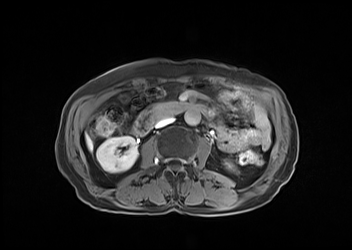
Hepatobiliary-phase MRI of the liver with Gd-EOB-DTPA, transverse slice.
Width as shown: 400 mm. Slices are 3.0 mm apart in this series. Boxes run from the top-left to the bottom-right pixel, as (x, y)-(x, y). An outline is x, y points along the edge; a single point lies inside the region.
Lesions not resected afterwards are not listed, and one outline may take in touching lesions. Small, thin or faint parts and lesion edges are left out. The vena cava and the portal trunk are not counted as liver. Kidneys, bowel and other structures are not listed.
The liver lies at outline (85, 133) (86, 133) (87, 134) (87, 135) (89, 137) (89, 138) (90, 139) (90, 140) (91, 141) (91, 143) (92, 144) (92, 151) (91, 152) (88, 150) (88, 146) (87, 145) (87, 142) (86, 141) (86, 137) (85, 136). Right paraspinal muscle group: outline (160, 178) (163, 178) (171, 187) (171, 192) (165, 197) (166, 201) (163, 204) (158, 204) (149, 199) (143, 199) (136, 204) (128, 204) (120, 201) (116, 197) (116, 192) (124, 187) (140, 187) (149, 183) (152, 179). The left paraspinal muscle group is seen at outline (187, 180) (199, 181) (203, 186) (206, 181) (210, 181) (213, 183) (215, 188) (223, 187) (232, 189) (236, 193) (236, 199) (223, 206) (207, 204) (204, 201) (198, 204) (186, 203) (186, 197) (182, 194) (181, 185).
No resected lesion lies on this slice.